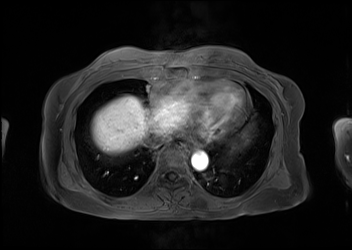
Gadoxetic acid (Gd-EOB-DTPA) enhanced liver MRI, hepatobiliary phase: 6 axial slices through the liver, ordered from head to feet.
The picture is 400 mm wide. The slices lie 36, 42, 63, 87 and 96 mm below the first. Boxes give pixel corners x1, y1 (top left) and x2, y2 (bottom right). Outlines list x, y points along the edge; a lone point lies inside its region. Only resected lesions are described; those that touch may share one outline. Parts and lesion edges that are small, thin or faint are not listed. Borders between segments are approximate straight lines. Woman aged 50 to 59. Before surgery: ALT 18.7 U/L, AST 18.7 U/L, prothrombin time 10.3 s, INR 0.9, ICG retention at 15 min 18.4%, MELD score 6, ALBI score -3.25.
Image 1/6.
Shows segments IV and VIII.
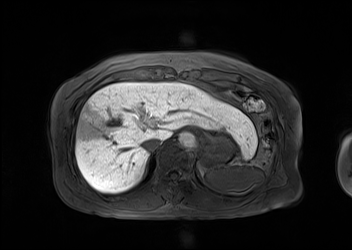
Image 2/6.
Shows segments I, II, IV, VII and VIII. Hepatic lesion at x1=105 y1=114 x2=124 y2=126, in segment VIII, extending into segment IV, longest diameter 24 mm here, darker than the surrounding parenchyma.
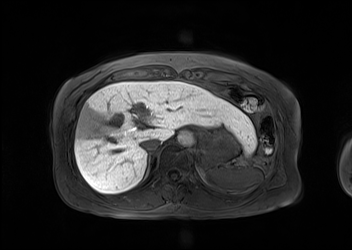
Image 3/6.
Shows segments I, II, IV, VII and VIII. Hepatic lesion at x1=105 y1=112 x2=124 y2=128, lying in segment VIII, partly also segment IV, measuring 26 mm on this slice, hypointense to the surrounding liver.
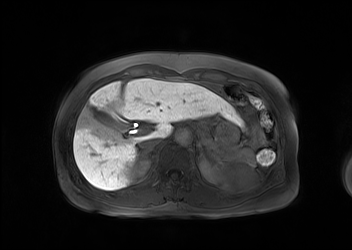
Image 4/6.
Shows segments I, III, IV, V and VI.
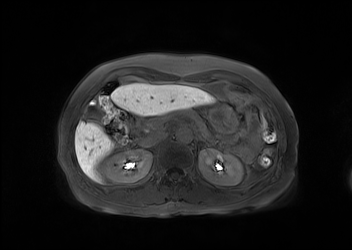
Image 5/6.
Shows segments III, V and VI.
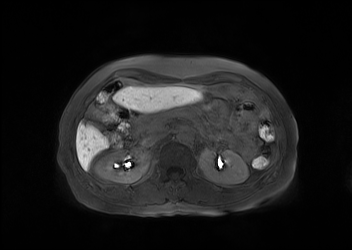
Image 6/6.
Shows segments III, V and VI.
Summary: hepatic lesion in segments IV and VIII, up to 26 mm across; later resected. Pathology result on record: hepatocellular carcinoma with intrahepatic cholangiocarcinoma. Non-tumoral liver on pathology: fibrosis or cirrhosis.
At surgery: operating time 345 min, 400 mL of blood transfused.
Outcome: no grade B/C post-hepatectomy liver failure.